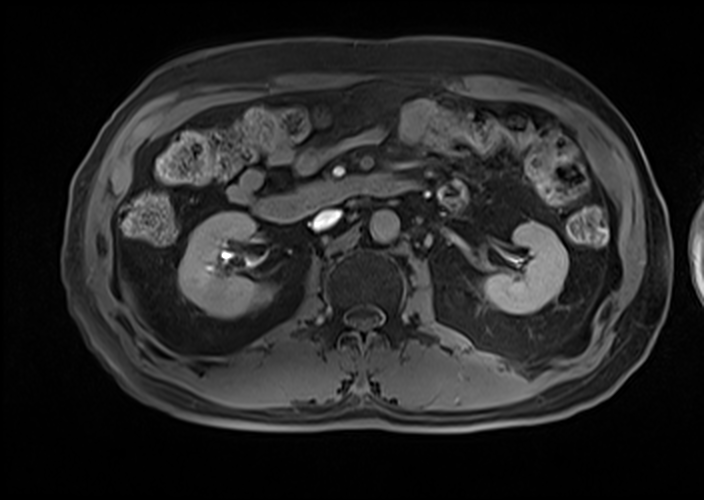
Preoperative liver MRI, hepatobiliary phase (gadoxetate), axial image.
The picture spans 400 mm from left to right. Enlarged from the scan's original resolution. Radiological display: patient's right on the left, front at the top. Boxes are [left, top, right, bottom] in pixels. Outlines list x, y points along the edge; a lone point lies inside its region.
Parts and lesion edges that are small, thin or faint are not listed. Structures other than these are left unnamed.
{"right paraspinal muscle group (erector spinae)": "[204, 340, 355, 405]", "left paraspinal muscle group (erector spinae)": "[368, 342, 523, 407]"}